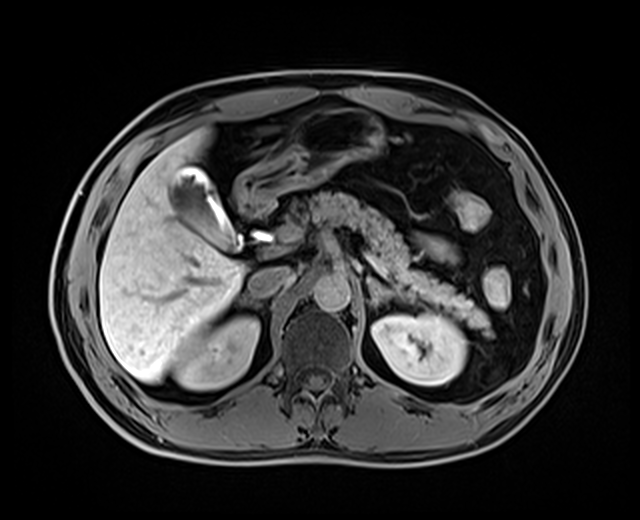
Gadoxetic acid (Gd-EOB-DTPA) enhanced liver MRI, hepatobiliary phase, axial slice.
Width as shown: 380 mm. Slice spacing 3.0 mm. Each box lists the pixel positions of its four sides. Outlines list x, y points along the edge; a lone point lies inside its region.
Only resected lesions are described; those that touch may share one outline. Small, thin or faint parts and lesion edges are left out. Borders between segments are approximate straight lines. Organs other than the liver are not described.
Segment IV lies at outline (196, 130) (205, 130) (207, 132) (205, 143) (193, 157) (184, 161) (169, 179) (148, 167) (152, 160) (157, 158) (166, 148) (169, 148) (172, 144). Segment V: left=100, top=168, right=241, bottom=315. Segment VI is seen at outline (230, 294) (233, 297) (223, 309) (200, 323) (179, 342) (161, 375) (153, 381) (144, 381) (130, 373) (118, 361) (104, 335) (100, 316) (106, 314).
No lesion that was later resected is cut by this slice.